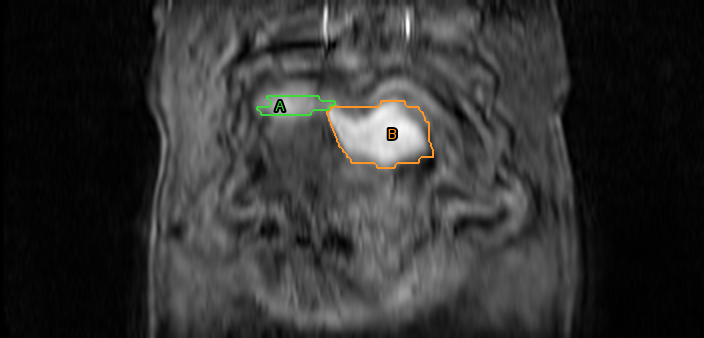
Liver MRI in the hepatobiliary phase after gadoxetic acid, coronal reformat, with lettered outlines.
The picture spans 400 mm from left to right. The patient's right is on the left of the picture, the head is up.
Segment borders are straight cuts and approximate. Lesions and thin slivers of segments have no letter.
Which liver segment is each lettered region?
A: Couinaud segment IV
B: Couinaud segment III